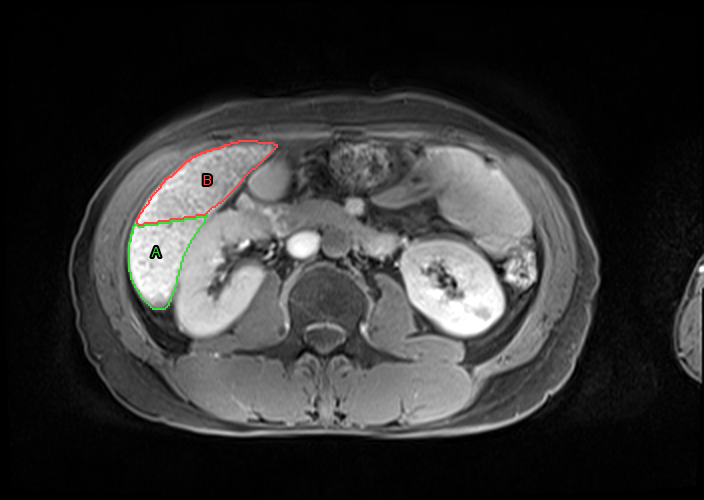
Hepatobiliary-phase MRI of the liver with Gd-EOB-DTPA, axial image, with regions outlined and lettered.
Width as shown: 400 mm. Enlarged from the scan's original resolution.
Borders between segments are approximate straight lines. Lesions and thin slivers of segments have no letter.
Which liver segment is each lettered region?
A: S6
B: S5